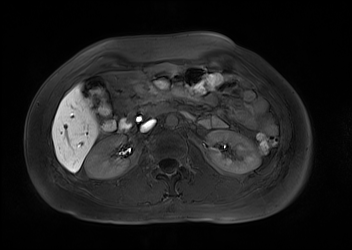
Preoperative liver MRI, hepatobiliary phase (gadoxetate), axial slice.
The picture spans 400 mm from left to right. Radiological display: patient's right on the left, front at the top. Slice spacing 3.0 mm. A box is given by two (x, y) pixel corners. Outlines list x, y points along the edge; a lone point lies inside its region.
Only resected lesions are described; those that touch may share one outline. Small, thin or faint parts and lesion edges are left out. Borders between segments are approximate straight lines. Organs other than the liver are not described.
Segment V (right anterior section, inferior) is seen at outline (77, 84) (80, 84) (79, 90) (81, 95) (95, 121) (96, 134) (89, 149) (57, 156) (52, 135) (55, 115) (65, 95). Segment VI (right posterior section, inferior) is seen at outline (87, 150) (88, 150) (88, 151) (83, 158) (80, 166) (75, 171) (71, 171) (68, 169) (58, 159) (58, 157).
No lesion that was later resected is cut by this slice.